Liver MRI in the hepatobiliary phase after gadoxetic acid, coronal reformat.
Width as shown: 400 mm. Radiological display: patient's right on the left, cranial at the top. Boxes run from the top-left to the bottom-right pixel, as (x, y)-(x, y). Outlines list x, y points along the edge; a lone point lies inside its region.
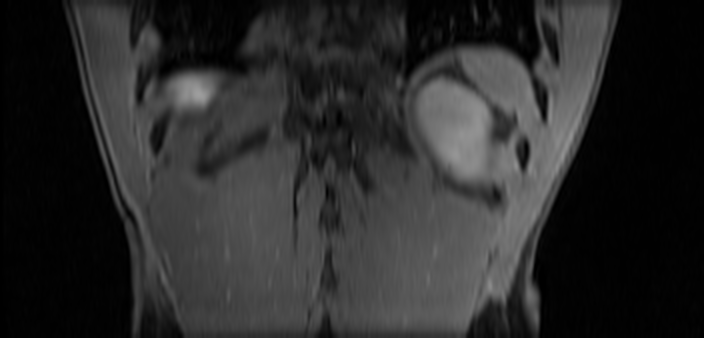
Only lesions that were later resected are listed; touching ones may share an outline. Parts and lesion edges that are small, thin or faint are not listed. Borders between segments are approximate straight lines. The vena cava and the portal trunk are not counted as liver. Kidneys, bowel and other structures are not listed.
Findings:
- Liver: (186, 94)
- Spleen: (466, 53)-(527, 99)